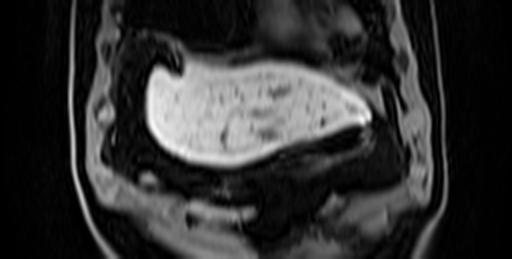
Hepatobiliary-phase MRI of the liver with Gd-EOB-DTPA, coronal reconstruction from the axial series.
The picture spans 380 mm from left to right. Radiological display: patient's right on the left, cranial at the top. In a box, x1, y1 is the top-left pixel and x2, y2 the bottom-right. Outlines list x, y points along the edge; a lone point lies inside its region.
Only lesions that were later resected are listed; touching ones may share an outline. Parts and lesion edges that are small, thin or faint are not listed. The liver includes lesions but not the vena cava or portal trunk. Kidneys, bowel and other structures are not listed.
The liver occupies x1=140 y1=61 x2=375 y2=165.